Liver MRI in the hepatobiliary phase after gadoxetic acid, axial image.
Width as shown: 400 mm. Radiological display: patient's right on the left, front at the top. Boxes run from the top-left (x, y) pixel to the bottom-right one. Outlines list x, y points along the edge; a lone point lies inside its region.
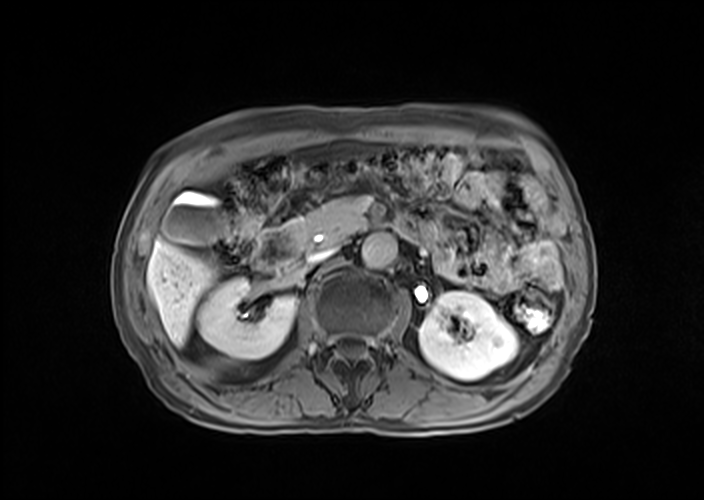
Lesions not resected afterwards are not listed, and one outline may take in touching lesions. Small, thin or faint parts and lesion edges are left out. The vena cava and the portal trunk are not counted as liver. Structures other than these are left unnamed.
The liver lies at (148, 242) to (209, 343). The right paraspinal musculature is seen at (218, 372) to (345, 419). The left paraspinal musculature lies at (360, 366) to (491, 419).
No lesion that was later resected is cut by this slice.